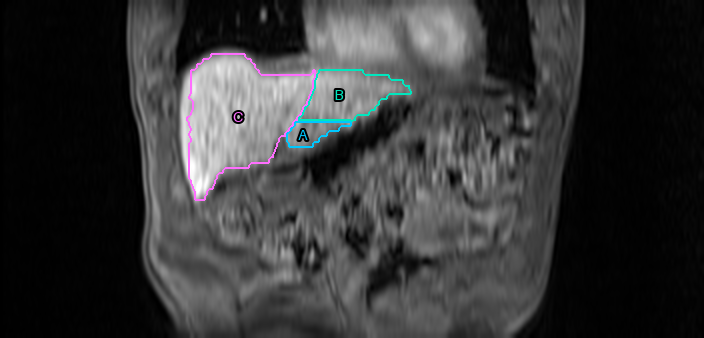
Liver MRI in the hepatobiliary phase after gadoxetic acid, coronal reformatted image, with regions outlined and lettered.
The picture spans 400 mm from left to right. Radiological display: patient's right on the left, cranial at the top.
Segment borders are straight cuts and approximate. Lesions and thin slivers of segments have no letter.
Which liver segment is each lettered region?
A: segment 3
B: segment 2
C: segment 4